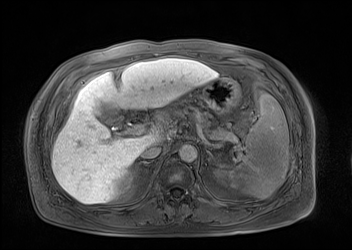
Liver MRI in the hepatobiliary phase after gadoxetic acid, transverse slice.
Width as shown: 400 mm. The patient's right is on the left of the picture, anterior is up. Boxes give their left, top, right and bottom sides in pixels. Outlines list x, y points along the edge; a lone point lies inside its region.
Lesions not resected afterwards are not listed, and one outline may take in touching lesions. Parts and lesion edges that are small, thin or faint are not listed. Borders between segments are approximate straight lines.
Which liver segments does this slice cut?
Segments I, III, IV, V and VI.
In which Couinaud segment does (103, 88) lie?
Segment IV.
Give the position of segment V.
Outline (83, 86) (103, 107) (101, 114) (96, 118) (110, 131) (113, 137) (143, 138) (146, 147) (140, 154) (58, 137) (70, 116) (73, 104) (75, 103).
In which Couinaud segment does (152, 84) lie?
Segment III.
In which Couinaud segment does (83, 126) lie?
Segment V.